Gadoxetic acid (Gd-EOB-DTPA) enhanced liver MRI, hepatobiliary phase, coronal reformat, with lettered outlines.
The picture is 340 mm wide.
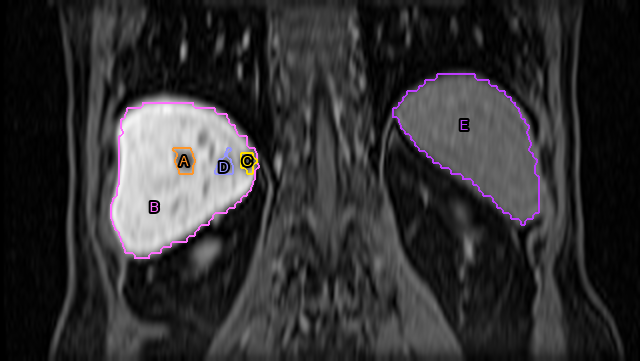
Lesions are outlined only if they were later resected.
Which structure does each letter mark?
A: hepatic lesion (later resected)
B: liver
C: hepatic lesion (later resected)
D: hepatic lesion (later resected)
E: spleen